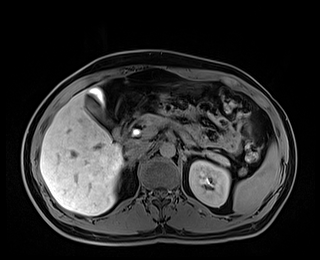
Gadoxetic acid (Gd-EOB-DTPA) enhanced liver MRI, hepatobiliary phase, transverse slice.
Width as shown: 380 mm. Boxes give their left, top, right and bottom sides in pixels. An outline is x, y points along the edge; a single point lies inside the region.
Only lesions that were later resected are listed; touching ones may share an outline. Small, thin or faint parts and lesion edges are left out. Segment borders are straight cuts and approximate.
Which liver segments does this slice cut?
S4, S5 and S6.
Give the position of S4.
Outline (81, 92) (84, 92) (84, 95) (83, 96) (83, 105) (81, 104) (79, 102) (78, 102) (76, 100) (75, 100) (73, 98) (72, 98) (74, 96) (75, 96) (77, 94) (79, 94).
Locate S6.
Outline (117, 155) (121, 156) (121, 165) (113, 187) (114, 201) (106, 210) (95, 215) (80, 213) (68, 209) (60, 204) (47, 185) (40, 167).
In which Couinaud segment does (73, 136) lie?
S5.
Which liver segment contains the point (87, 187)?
S6.